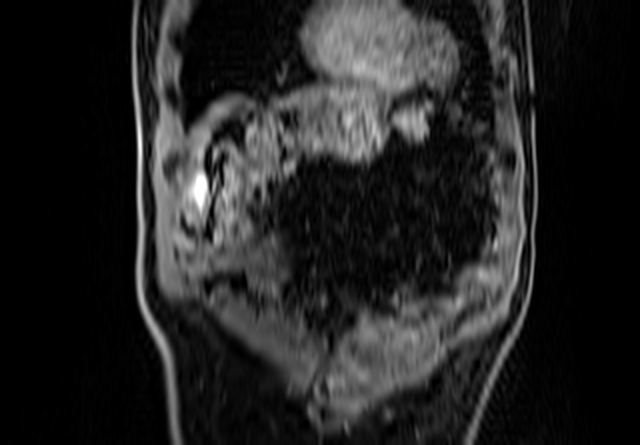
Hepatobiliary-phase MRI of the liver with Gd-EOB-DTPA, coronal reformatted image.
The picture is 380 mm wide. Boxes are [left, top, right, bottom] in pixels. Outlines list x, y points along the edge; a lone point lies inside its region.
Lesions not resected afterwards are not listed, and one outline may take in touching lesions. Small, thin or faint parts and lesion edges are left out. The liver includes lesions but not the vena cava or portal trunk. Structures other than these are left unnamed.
Located structures:
- Liver: (206, 124)
This slice passes through no resected lesion.